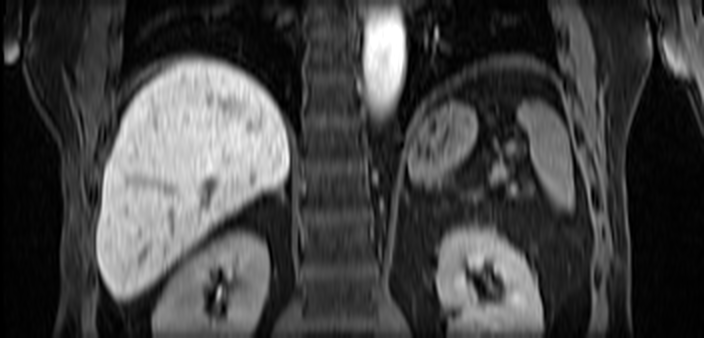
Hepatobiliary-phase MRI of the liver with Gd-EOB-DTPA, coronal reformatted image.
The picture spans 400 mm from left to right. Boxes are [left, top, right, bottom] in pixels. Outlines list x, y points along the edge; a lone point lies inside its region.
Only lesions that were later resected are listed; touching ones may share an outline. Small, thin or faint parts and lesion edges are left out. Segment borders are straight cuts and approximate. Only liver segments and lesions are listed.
{"S6": "outline 116,137 286,137 289,167 282,184 276,189 261,189 254,200 230,216 222,216 166,274 157,276 151,289 143,289 132,300 115,300 106,289 94,244 104,165", "S7": "outline 181,58 208,58 211,63 230,63 233,69 242,69 275,101 285,136 116,136 122,125 120,117 142,85 163,69 170,69"}
No resected lesion lies on this slice.